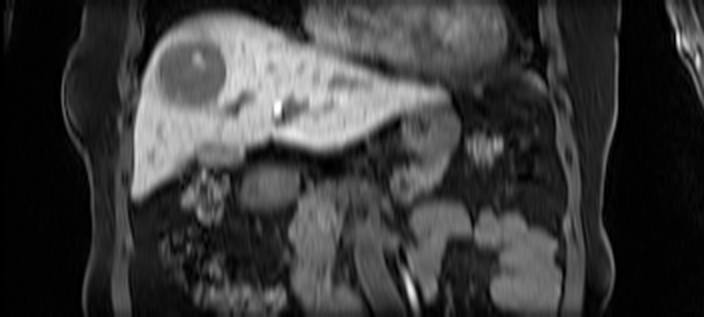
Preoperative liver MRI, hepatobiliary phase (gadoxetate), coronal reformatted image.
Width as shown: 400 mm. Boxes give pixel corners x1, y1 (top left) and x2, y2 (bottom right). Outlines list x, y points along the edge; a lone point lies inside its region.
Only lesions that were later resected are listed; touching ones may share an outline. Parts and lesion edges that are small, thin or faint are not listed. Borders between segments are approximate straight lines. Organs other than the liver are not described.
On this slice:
- Segment II (left lateral section, superior): outline 318,53 344,58 346,63 356,63 359,69 382,74 385,79 414,79 417,85 439,85 445,99 442,105 415,105 412,110 308,110 306,101 316,83
- Segment III (left lateral section, inferior): outline 303,111 393,111 393,114 378,121 362,136 355,136 352,142 343,142 340,147 303,147 300,142 285,142 280,136 284,127
- Segment IV (left medial section): outline 244,16 249,21 262,21 297,48 317,53 309,99 304,105 283,105 277,117 277,125 283,127 279,136 267,136 264,142 251,142 248,147 240,147 236,141 238,127 244,125
- Segment V (right anterior section, inferior): outline 136,127 237,127 235,141 239,147 197,147 147,194 132,194
- Segment VIII (right anterior section, superior): outline 206,11 233,11 235,16 243,16 243,125 136,126 142,85 156,48 175,26 181,26 193,16 204,16
- Liver lesion: outline 175,37 208,37 219,43 225,54 225,88 216,105 206,110 179,110 176,105 167,105 166,96 156,88 158,54 164,51 164,43; lying in segment VIII; longest diameter 46 mm here; hypointense to the surrounding liver